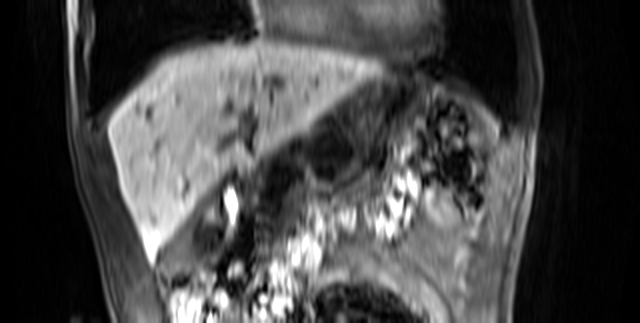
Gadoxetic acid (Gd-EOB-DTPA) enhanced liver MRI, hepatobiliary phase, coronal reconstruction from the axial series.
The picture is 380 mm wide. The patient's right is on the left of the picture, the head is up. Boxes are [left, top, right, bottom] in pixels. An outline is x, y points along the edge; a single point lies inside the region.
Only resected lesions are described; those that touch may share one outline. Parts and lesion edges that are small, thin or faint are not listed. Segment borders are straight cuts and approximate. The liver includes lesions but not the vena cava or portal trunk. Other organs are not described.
{"liver": "outline 255,40 356,50 381,61 383,74 349,90 321,110 308,130 263,155 254,150 260,117 247,110 237,127 243,160 235,160 206,191 186,196 191,205 175,230 155,251 146,251 110,145 108,127 116,107 173,50 253,45"}
No resected lesion lies on this slice.